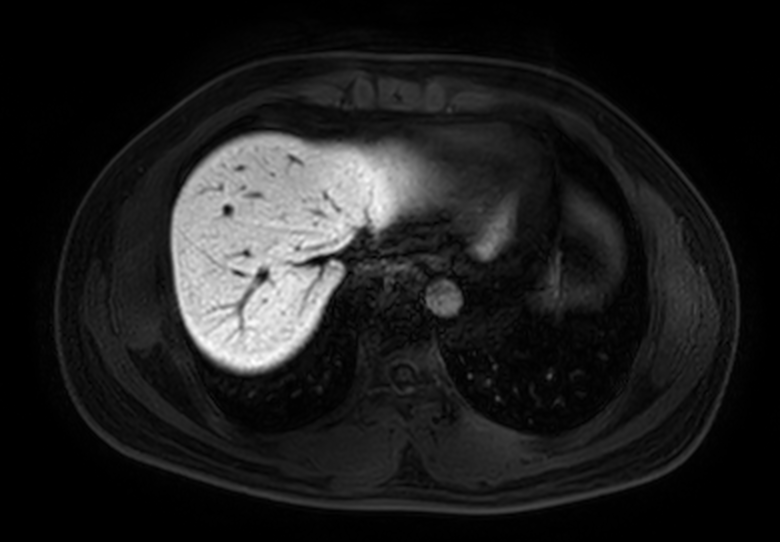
Gd-EOB-DTPA MRI, hepatobiliary phase, before liver resection, transverse slice.
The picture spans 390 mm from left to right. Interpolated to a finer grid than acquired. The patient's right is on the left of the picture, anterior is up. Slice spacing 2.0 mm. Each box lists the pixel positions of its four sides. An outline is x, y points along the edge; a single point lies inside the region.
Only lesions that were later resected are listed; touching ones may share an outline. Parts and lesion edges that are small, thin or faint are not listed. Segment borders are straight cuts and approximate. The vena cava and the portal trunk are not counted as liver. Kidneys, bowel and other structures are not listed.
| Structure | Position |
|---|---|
| liver | left=168, top=134, right=449, bottom=367 |